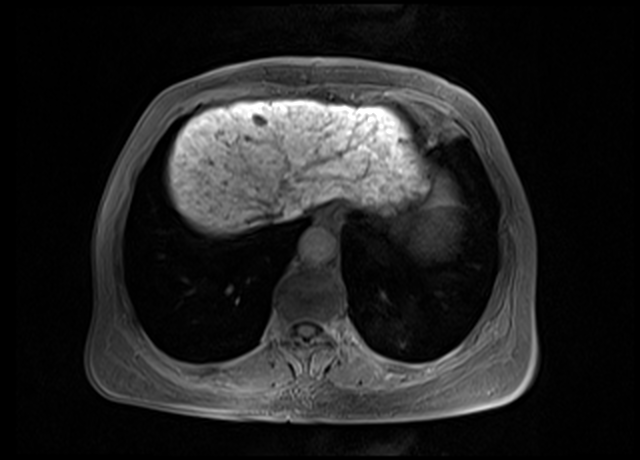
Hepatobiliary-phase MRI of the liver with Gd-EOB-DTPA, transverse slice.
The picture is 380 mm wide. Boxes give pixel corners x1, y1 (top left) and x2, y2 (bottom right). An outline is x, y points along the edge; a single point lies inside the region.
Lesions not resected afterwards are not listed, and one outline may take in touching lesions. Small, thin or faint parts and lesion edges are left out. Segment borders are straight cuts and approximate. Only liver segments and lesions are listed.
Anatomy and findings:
- Segment I: outline 286,200 299,202 303,206 303,211 293,219 284,219 284,216 282,215 282,204
- Segment II: outline 282,100 311,100 326,106 387,110 397,118 405,132 405,143 415,158 421,187 397,201 385,203 360,203 347,197 332,197 304,207 299,201 294,201
- Segment IV: outline 242,102 283,102 293,199 273,205 264,203 189,155 174,151 180,132 192,118 208,110 229,108
- Segment VII: outline 250,218 251,218 251,223 249,225 246,225 243,229 236,229 235,231 212,231 211,229 206,229 205,227 202,227 200,225 200,224 203,224 204,222 223,222 224,220 249,220
- Segment VIII: outline 174,152 189,156 267,207 249,219 192,221 178,209 172,197 170,158